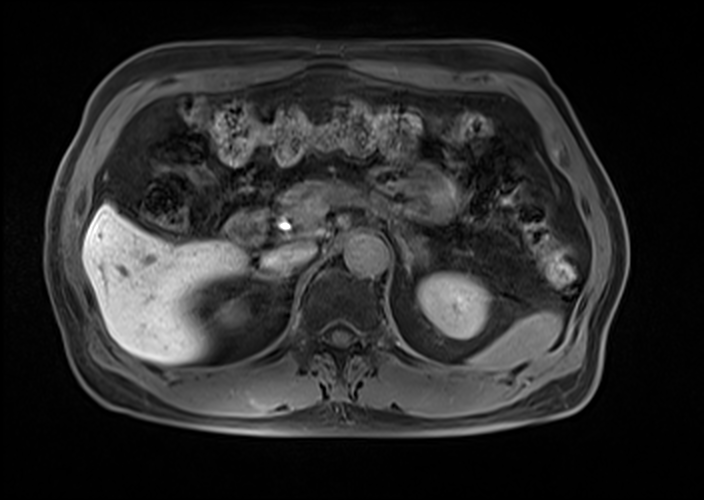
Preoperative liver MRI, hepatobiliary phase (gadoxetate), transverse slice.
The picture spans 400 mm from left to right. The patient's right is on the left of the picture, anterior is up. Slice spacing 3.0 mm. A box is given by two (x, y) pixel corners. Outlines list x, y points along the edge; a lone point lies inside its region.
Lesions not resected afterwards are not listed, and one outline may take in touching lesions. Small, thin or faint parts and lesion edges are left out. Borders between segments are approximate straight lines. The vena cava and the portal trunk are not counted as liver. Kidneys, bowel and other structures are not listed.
The liver is seen at (82, 202)-(245, 363). The spleen lies at (478, 314)-(559, 367). The right paraspinal muscle group (erector spinae) is seen at (174, 354)-(337, 411). Left paraspinal muscle group (erector spinae): (348, 356)-(513, 411).
No lesion that was later resected is cut by this slice.